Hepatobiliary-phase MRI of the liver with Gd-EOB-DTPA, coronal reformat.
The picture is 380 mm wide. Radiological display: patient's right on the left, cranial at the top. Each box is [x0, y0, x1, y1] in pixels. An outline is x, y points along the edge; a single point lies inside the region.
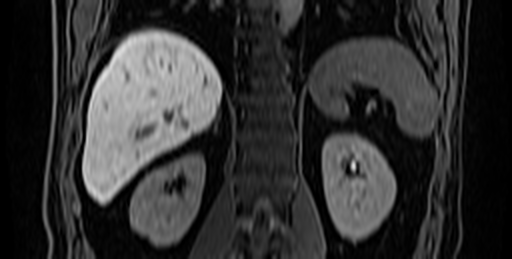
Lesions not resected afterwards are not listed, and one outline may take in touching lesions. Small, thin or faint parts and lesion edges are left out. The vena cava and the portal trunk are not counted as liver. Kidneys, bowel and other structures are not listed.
{"liver": "[80, 28, 221, 205]", "spleen": "outline 359,36 384,36 409,49 433,94 435,128 422,137 409,133 390,94 378,84 369,84 353,68 342,84 329,86 343,102 345,116 322,112 308,83 314,61 334,45"}
No lesion that was later resected is cut by this slice.